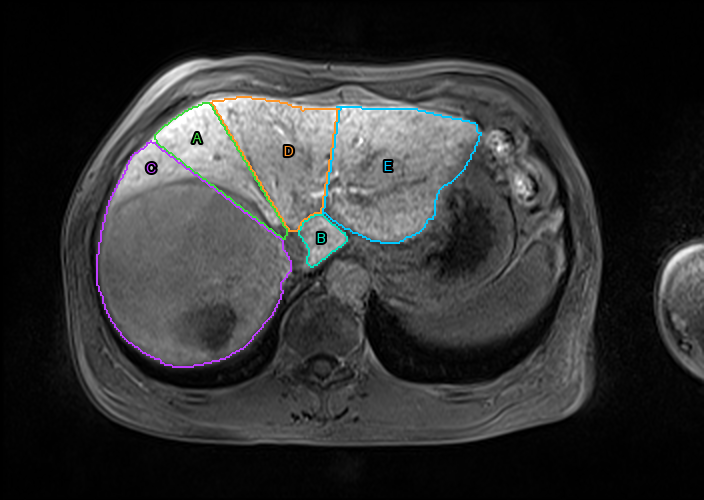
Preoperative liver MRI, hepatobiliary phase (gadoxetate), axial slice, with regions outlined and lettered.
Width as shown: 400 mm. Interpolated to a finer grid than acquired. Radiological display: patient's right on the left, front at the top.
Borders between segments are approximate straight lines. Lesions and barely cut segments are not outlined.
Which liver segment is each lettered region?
A: segment VIII (right anterior section, superior)
B: segment I (caudate lobe)
C: segment VII (right posterior section, superior)
D: segment IV (left medial section)
E: segment II (left lateral section, superior)